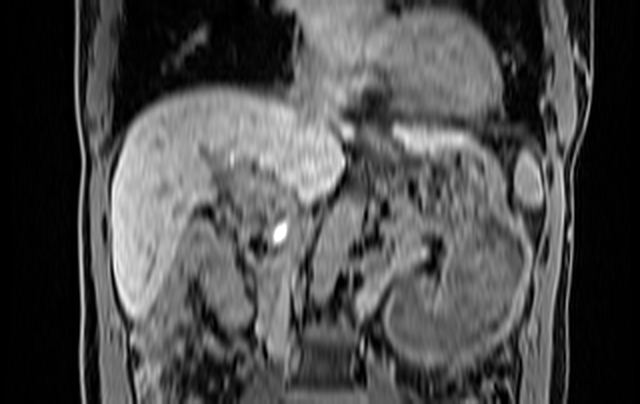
Gd-EOB-DTPA MRI, hepatobiliary phase, before liver resection, coronal reformat.
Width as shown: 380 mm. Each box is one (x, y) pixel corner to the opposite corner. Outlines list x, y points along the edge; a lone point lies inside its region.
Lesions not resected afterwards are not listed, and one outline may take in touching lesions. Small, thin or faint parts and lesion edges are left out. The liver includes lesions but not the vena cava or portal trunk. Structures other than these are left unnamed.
Liver: outline 203,86 230,86 290,106 297,131 307,121 326,121 337,136 337,121 354,121 357,135 339,142 345,157 339,180 314,201 295,196 267,166 210,166 213,200 197,203 149,311 127,317 114,281 110,225 122,142 137,116 and box (390, 121) to (473, 150). Spleen: (516, 157) to (543, 206).
This slice passes through no resected lesion.